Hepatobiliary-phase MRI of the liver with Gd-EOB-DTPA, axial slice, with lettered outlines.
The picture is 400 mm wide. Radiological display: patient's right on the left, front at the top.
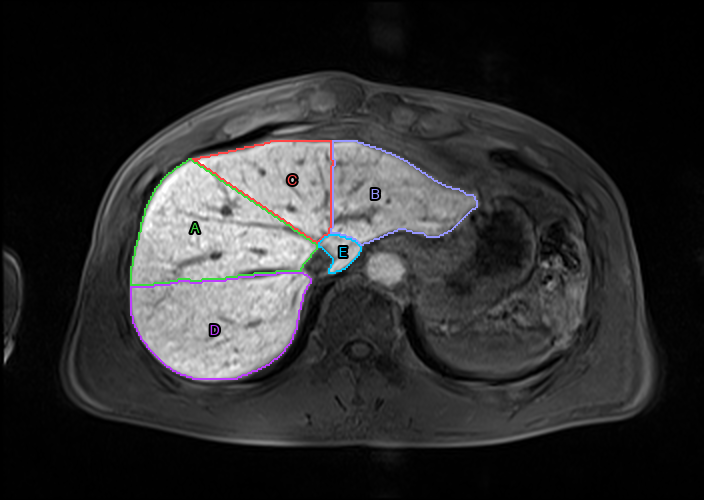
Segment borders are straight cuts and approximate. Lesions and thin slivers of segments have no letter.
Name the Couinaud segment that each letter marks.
A: segment VIII (right anterior section, superior)
B: segment II (left lateral section, superior)
C: segment IV (left medial section)
D: segment VII (right posterior section, superior)
E: segment I (caudate lobe)